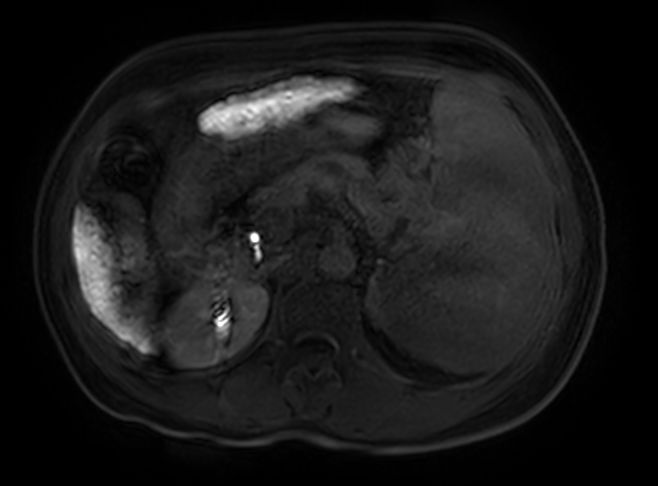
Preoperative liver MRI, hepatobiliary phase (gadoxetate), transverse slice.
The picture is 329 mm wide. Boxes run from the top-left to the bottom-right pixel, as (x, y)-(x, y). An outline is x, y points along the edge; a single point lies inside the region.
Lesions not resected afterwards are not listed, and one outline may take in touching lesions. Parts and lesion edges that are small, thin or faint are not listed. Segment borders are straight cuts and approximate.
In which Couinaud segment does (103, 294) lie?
Segment VI (right posterior section, inferior).
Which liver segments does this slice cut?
Segments III, V and VI.
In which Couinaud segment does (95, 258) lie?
Segment V (right anterior section, inferior).
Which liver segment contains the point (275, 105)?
Segment III (left lateral section, inferior).